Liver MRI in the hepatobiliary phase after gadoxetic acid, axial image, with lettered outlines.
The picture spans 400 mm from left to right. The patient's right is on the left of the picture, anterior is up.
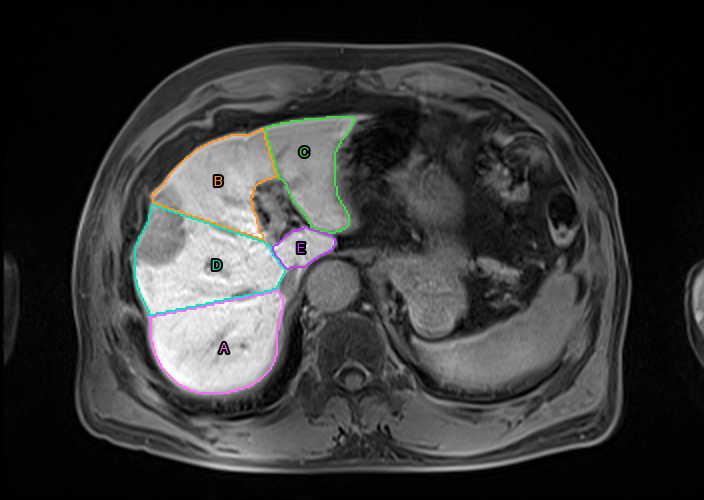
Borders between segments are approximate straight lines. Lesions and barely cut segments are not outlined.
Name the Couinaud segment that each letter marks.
A: segment VII
B: segment IV
C: segment III
D: segment VIII
E: segment I